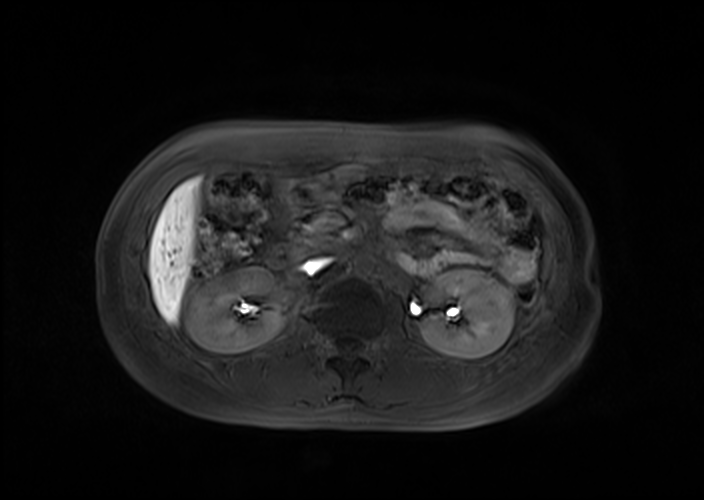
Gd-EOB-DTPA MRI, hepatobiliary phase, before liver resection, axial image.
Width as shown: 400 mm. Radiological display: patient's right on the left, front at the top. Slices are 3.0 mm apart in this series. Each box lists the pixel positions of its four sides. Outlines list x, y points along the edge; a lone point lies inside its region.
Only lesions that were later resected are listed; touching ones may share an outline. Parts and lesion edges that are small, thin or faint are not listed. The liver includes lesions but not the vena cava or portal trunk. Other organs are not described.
Anatomy and findings:
- Liver: left=148, top=176, right=201, bottom=325
- Right paraspinal musculature: (278, 381)
- Left paraspinal musculature: (399, 380)
This slice passes through no resected lesion.